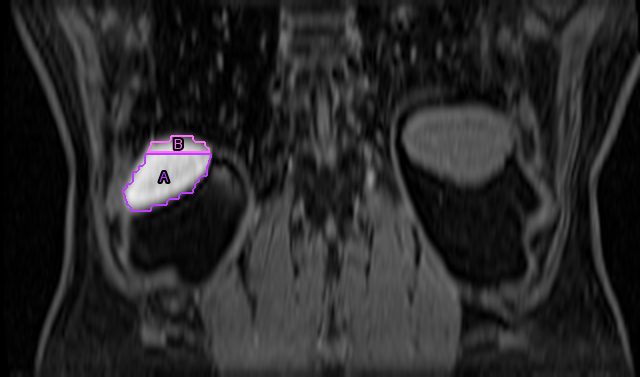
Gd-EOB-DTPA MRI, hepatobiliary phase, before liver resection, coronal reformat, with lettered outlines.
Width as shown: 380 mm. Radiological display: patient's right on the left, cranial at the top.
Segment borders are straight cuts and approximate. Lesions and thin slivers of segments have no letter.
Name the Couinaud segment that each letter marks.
A: segment VI (right posterior section, inferior)
B: segment VII (right posterior section, superior)